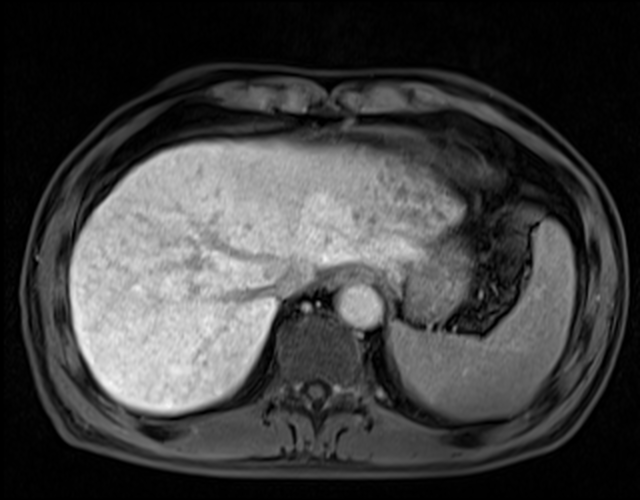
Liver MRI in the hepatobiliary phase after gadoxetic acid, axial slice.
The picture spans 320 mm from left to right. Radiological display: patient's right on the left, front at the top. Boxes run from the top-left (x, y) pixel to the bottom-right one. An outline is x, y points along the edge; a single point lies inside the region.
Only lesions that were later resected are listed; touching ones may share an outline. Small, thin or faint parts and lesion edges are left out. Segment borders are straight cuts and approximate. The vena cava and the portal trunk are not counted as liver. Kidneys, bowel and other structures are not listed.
{"liver": "outline 196,138 279,138 409,156 465,200 465,211 423,246 423,261 400,263 397,275 365,263 314,267 311,281 297,269 280,273 263,296 277,304 267,335 227,395 185,409 132,405 98,381 78,345 70,317 72,250 90,208 130,166", "spleen": "outline 548,222 561,226 567,236 573,289 559,353 541,383 509,413 452,415 422,403 394,359 390,347 394,328 472,344 493,338 530,291 536,267 534,240", "focal liver lesion": "outline 392,156 409,156 443,180 465,200 463,215 439,235 412,233 397,239 376,239 326,199 332,190 357,186 373,178; in segment II; measuring 70 mm on this slice"}